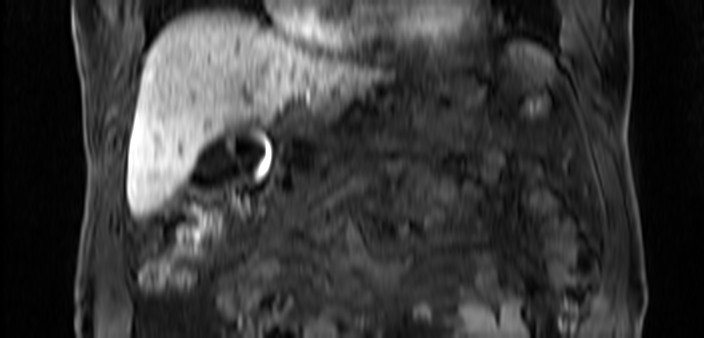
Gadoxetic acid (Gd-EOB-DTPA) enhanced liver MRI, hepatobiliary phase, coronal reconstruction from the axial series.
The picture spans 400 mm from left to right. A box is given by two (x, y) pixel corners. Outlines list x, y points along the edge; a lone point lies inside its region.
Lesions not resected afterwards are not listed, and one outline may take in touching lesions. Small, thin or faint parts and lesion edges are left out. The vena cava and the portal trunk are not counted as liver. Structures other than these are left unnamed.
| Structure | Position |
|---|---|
| liver | outline (190, 11) (237, 11) (239, 16) (256, 21) (261, 32) (288, 42) (297, 53) (334, 58) (337, 63) (360, 63) (363, 69) (376, 69) (379, 77) (354, 94) (287, 99) (271, 120) (229, 120) (222, 131) (203, 143) (187, 178) (166, 200) (152, 210) (133, 210) (128, 199) (128, 154) (146, 59) (170, 22) |
No lesion that was later resected is cut by this slice.